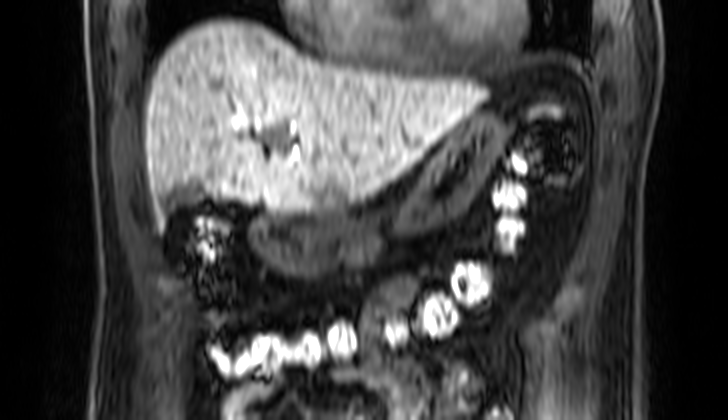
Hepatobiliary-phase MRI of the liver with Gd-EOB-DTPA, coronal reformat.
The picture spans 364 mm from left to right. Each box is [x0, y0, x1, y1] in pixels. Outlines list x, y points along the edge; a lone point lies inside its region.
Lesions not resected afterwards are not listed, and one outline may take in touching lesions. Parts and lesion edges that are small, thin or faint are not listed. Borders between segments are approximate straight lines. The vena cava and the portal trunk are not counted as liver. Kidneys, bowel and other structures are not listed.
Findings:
- Liver: [146, 20, 483, 219]
- Focal liver lesion: [312, 188, 347, 219]; located in Couinaud segment III; 19 mm across on this slice; darker than the surrounding parenchyma